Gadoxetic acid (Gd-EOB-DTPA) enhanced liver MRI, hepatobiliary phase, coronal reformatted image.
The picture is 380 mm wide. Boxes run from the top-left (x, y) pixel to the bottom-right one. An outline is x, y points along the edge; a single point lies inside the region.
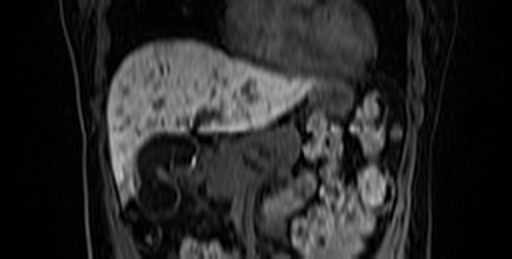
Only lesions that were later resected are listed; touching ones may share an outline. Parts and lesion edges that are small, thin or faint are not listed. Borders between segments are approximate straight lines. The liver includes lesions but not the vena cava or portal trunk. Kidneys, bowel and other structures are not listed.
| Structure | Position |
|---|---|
| liver | outline 153,41 202,41 235,62 261,66 273,74 312,74 315,78 332,78 339,85 313,85 271,122 251,126 248,131 203,131 202,128 219,119 222,112 199,110 186,131 156,131 144,139 129,165 135,173 133,187 119,188 108,134 108,95 122,62 |